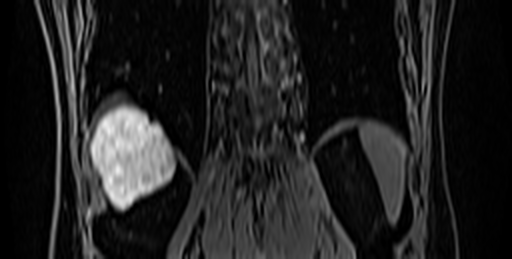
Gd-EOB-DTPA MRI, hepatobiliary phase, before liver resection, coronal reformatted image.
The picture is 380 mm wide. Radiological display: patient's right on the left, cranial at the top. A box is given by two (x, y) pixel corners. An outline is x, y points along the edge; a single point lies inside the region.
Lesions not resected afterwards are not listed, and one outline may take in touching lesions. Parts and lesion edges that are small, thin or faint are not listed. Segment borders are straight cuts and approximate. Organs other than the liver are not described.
Segment 6 lies at outline (102, 121) (148, 121) (150, 125) (158, 125) (171, 150) (173, 172) (169, 180) (153, 189) (151, 193) (141, 193) (123, 209) (114, 205) (104, 179) (92, 160) (92, 142). Segment 7: outline (121, 105) (126, 105) (128, 109) (138, 109) (140, 113) (145, 114) (147, 120) (102, 120) (107, 113) (113, 113).